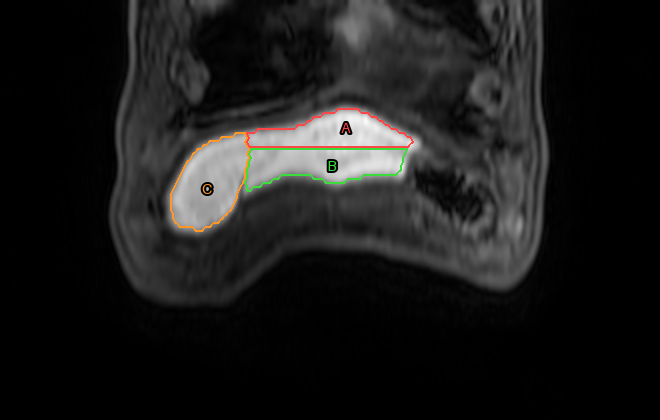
Gd-EOB-DTPA MRI, hepatobiliary phase, before liver resection, coronal reformat, with lettered outlines.
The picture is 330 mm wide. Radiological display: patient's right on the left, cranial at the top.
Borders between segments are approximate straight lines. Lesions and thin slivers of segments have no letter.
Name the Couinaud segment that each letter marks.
A: Couinaud segment II
B: Couinaud segment III
C: Couinaud segment IV